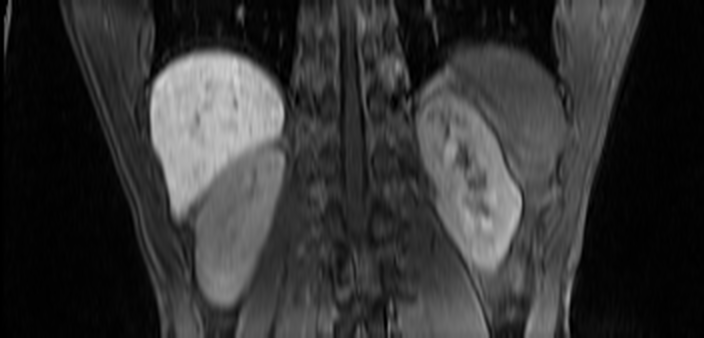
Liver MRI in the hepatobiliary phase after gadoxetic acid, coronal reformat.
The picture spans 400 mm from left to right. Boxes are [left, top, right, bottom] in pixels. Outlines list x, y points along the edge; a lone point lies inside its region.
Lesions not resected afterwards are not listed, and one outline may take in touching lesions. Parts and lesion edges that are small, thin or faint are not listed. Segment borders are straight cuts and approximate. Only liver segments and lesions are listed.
S6 occupies outline 156,148 257,148 257,151 237,157 216,179 212,179 175,226. S7 lies at outline 185,53 238,53 249,63 256,63 265,74 270,74 285,107 281,135 273,136 264,147 155,147 150,135 148,107 156,80.
No resected lesion lies on this slice.